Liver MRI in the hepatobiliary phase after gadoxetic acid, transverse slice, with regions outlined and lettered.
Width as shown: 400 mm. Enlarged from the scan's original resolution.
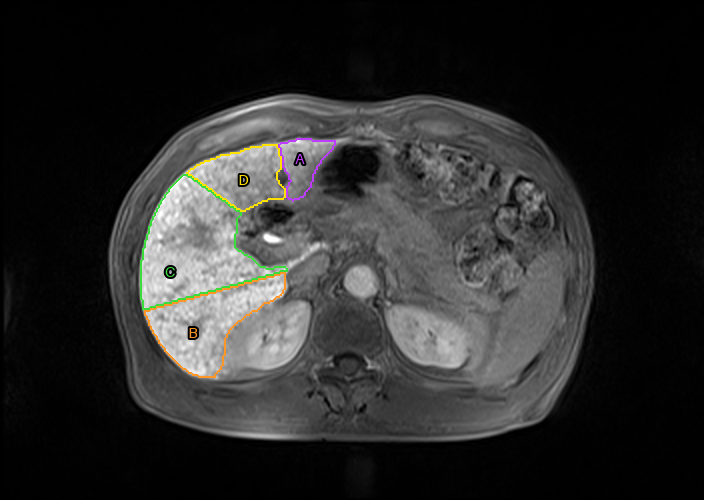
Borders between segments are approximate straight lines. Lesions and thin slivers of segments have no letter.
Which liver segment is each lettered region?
A: segment III (left lateral section, inferior)
B: segment VI (right posterior section, inferior)
C: segment V (right anterior section, inferior)
D: segment IV (left medial section)